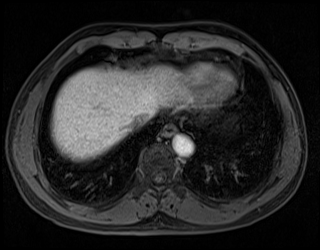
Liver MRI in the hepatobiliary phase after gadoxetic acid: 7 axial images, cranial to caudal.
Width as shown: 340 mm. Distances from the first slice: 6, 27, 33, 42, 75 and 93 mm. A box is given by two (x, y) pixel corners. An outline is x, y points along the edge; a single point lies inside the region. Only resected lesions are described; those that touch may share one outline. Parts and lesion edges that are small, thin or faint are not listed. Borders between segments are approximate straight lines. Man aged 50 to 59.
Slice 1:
Cuts S2, S4, S7 and S8.
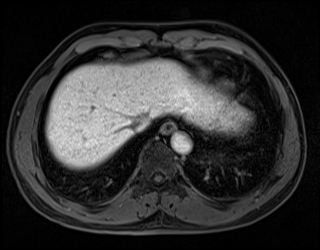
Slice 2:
Cuts S2, S4, S7 and S8.
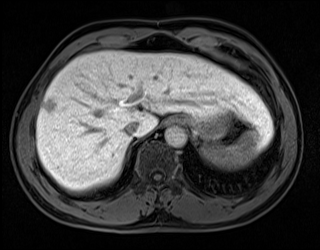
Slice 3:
Cuts S1, S2, S4, S7 and S8. Lesion at (41, 97)-(57, 114), in S8, 19 mm across on this slice, hypointense to the surrounding liver.
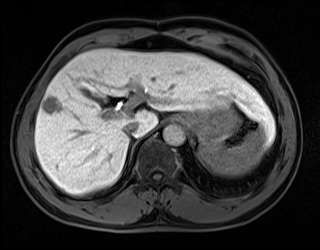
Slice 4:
Cuts S1, S2, S4, S7 and S8. Lesion at (41, 95)-(65, 116), located in S8, 27 mm across on this slice, hypointense relative to the liver.
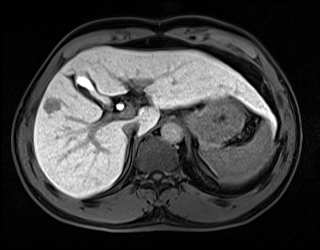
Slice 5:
Cuts S1, S3, S4, S7 and S8. Lesion at (43, 97)-(64, 117), in S8, measuring 24 mm on this slice, hypointense to the surrounding liver.
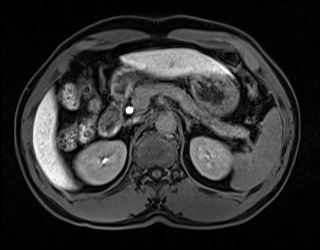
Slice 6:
Cuts S3, S5 and S6.
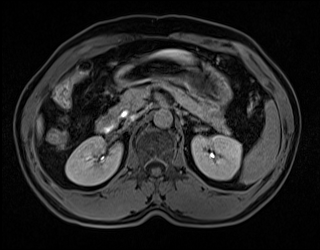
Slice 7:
Cuts S3.
Impression: lesion in S8, up to 31 mm across; later resected. Pathology after resection: hepatocellular carcinoma with intrahepatic cholangiocarcinoma. Non-tumoral liver on pathology: fibrosis or cirrhosis.